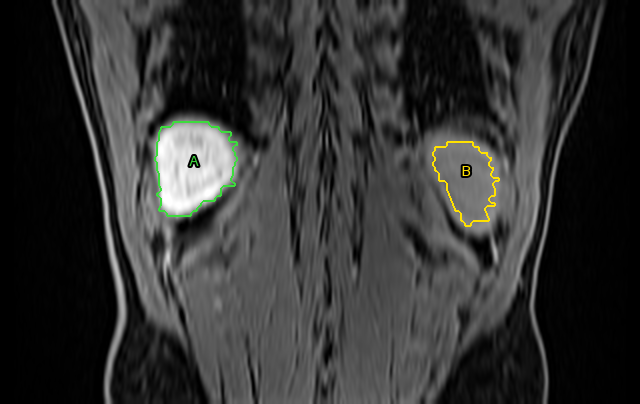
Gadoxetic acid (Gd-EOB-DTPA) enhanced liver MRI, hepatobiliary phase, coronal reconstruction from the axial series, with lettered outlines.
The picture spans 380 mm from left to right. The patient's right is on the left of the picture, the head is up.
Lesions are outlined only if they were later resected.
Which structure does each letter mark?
A: liver
B: spleen